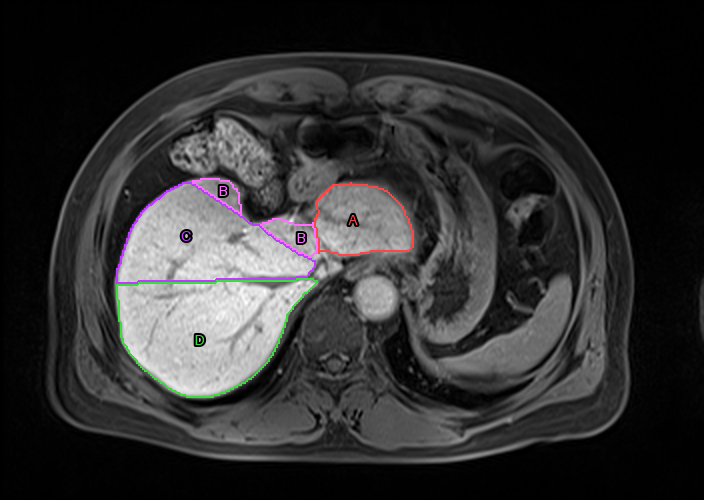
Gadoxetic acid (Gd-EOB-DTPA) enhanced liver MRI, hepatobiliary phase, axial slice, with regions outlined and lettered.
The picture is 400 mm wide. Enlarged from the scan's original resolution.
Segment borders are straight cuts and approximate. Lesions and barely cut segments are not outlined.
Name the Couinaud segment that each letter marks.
A: S3
B: S4
C: S8
D: S7